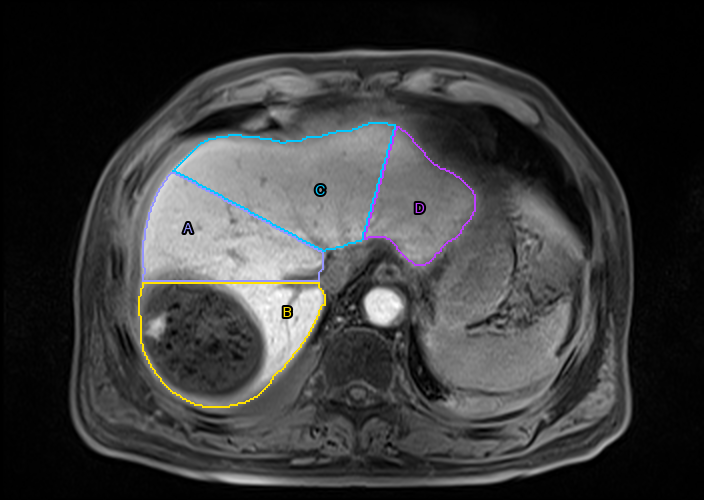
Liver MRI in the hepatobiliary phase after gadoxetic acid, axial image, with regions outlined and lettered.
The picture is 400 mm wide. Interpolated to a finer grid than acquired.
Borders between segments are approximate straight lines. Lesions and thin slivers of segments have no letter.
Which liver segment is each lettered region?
A: segment VIII
B: segment VII
C: segment IV
D: segment II